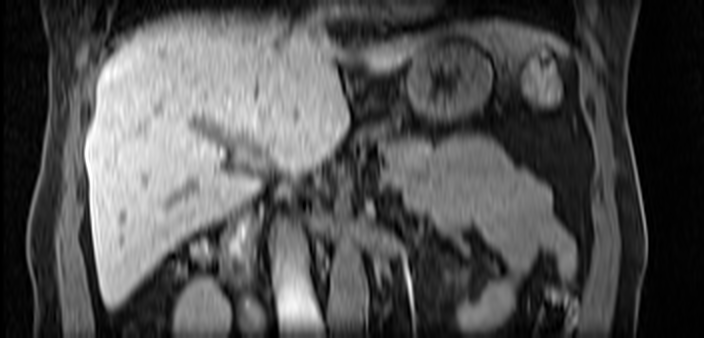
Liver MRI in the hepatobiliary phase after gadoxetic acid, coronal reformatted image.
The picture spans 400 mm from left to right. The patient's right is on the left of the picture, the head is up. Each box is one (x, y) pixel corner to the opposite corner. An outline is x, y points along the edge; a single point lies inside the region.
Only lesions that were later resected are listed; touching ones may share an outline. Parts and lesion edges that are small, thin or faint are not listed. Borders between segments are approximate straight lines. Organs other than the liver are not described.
Couinaud segment I lies at outline 307,42 312,42 337,70 341,93 347,101 345,109 349,125 320,163 313,163 310,168 283,168 264,146 262,133 268,112 284,84 288,83. Couinaud segment II occupies outline 399,37 434,37 435,40 427,41 418,52 409,52 394,68 373,68 368,61 372,48 379,42 396,42. Couinaud segment IV occupies outline 284,32 287,37 290,37 293,32 300,32 303,37 307,38 301,56 291,70 287,83 284,83. Couinaud segment V is seen at outline 91,126 263,127 261,136 229,131 215,138 223,162 238,164 247,180 255,180 253,194 167,247 116,311 104,304 94,252 86,167. Couinaud segment VIII occupies outline 164,11 283,11 279,27 283,32 283,88 267,112 264,126 92,125 98,80 106,64 120,51 124,40 122,33 127,26 143,26 145,21 162,16.